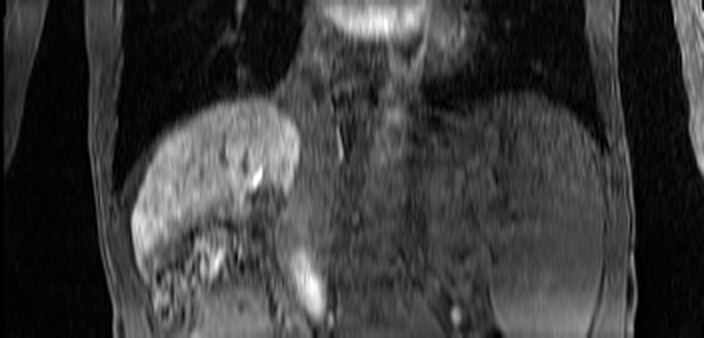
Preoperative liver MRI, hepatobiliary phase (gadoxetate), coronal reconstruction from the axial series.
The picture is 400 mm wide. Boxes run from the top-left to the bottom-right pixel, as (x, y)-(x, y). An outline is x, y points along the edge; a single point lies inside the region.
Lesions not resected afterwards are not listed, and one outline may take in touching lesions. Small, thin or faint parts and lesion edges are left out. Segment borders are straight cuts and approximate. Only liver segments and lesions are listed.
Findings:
- Segment V: outline (141, 184) (291, 188) (283, 194) (255, 194) (252, 200) (219, 200) (216, 205) (195, 210) (194, 221) (185, 221) (176, 231) (163, 231) (153, 244) (155, 252) (137, 258) (132, 212)
- Segment VIII: outline (233, 100) (276, 100) (281, 111) (291, 112) (289, 120) (297, 122) (301, 138) (292, 184) (142, 183) (142, 175) (150, 162) (148, 154) (154, 151) (152, 138) (159, 132) (166, 132) (169, 121) (198, 116) (211, 106) (230, 106)